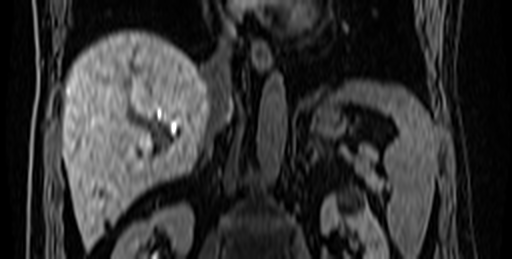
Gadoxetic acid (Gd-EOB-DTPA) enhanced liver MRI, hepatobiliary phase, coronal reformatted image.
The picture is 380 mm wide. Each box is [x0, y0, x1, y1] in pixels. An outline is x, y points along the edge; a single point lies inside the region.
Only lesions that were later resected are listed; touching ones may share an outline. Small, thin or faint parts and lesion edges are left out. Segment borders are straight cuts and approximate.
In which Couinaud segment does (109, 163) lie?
Segment V.
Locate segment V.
Outline 64,121 140,121 151,134 153,154 162,154 178,140 182,130 175,121 202,121 203,132 195,146 193,164 184,173 155,181 139,193 103,227 87,250 76,221 64,160.
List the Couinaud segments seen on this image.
Segments V and VIII.
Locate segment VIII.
Outline 129,28 136,28 138,32 154,32 162,40 168,40 195,65 207,94 207,116 204,121 64,120 66,86 72,65 97,40 103,40 111,32 127,32.